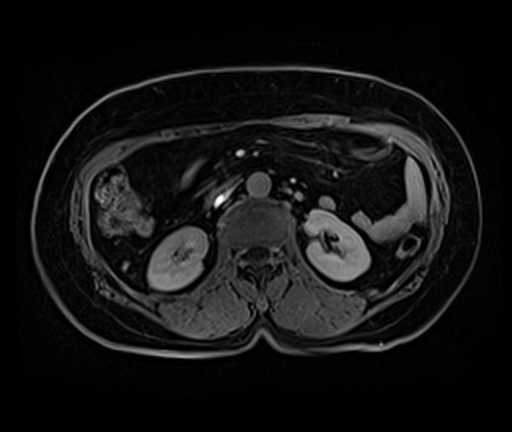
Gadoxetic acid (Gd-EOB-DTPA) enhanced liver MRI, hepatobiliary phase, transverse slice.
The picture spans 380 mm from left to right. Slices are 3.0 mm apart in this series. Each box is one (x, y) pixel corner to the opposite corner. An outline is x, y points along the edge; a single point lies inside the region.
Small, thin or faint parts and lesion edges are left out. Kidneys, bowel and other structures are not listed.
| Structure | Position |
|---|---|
| right back muscle group (paraspinal) | outline 232,270 238,282 249,284 255,292 255,297 247,304 247,325 223,335 194,337 174,329 160,315 160,304 175,304 197,298 202,290 209,290 225,280 |
| left back muscle group (paraspinal) | (266, 268) to (363, 335) |